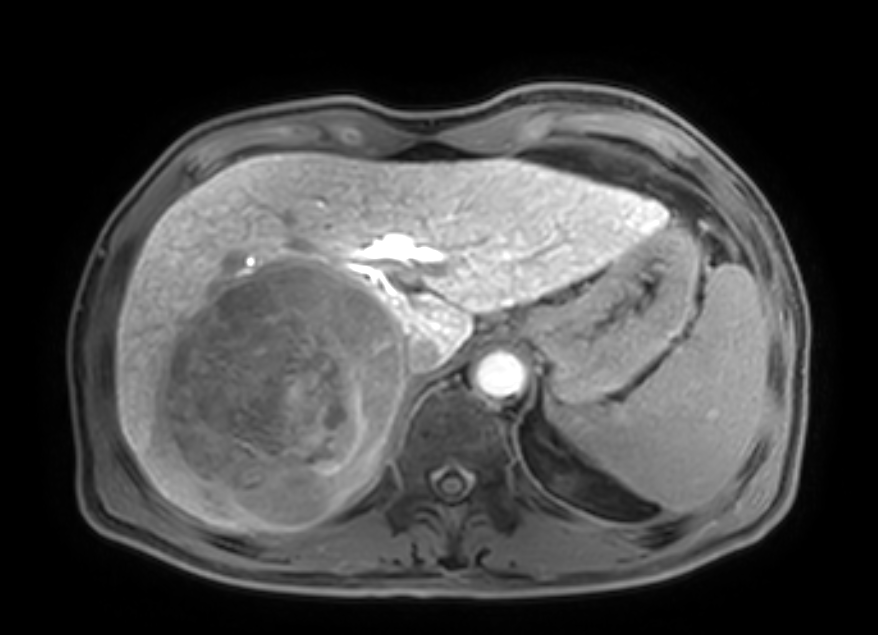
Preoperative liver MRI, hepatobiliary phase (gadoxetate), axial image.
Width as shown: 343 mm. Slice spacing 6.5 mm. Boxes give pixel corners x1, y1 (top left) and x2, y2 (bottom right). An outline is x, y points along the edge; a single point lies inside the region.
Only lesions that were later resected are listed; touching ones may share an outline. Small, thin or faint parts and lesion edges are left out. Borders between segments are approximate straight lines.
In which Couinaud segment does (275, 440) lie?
Segment VII.
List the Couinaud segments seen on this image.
Segments I, III, IV, VII and VIII.
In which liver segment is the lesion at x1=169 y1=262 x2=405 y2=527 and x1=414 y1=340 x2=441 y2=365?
Segment VII, partly also segment VIII.
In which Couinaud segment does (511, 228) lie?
Segment III.